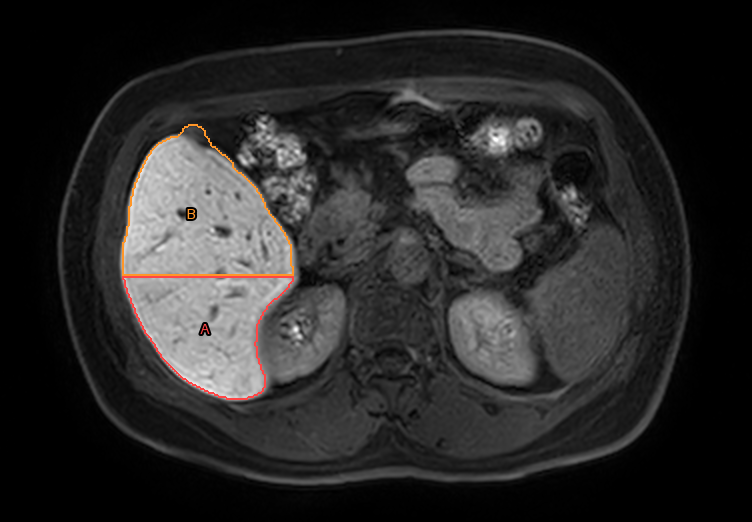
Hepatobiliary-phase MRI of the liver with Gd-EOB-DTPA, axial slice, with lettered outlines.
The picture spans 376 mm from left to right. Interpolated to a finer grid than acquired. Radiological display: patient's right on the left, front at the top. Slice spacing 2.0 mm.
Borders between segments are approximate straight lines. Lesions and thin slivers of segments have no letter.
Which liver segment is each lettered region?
A: segment 6
B: segment 5